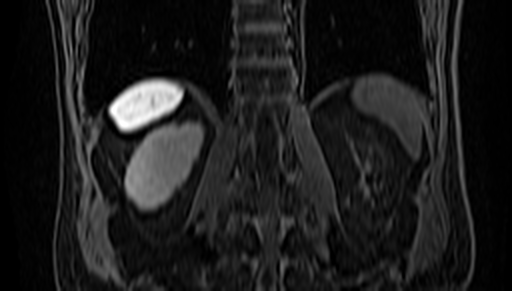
Liver MRI in the hepatobiliary phase after gadoxetic acid, coronal reconstruction from the axial series.
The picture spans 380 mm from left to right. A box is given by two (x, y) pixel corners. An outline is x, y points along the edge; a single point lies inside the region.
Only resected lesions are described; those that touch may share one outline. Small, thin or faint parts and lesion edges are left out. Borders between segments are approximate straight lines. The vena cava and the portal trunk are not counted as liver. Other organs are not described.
The liver lies at (110, 81)-(181, 128). The spleen lies at outline (366, 77) (389, 77) (397, 85) (404, 85) (413, 94) (419, 106) (421, 136) (417, 148) (412, 153) (388, 120) (376, 116) (366, 108) (358, 107) (354, 99) (354, 86).
No lesion that was later resected is cut by this slice.